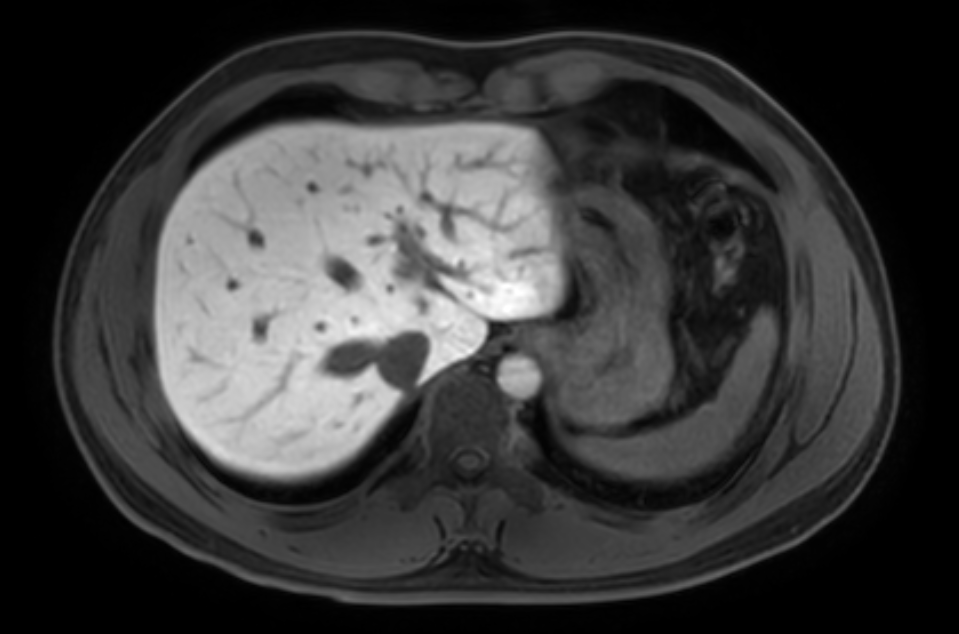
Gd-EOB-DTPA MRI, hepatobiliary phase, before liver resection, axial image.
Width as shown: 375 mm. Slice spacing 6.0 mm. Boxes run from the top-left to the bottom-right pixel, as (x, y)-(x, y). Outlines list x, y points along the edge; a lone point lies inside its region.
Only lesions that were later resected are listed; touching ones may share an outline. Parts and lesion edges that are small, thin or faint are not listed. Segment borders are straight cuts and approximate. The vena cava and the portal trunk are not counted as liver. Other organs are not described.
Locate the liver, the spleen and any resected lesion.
The liver is seen at (155, 123)-(563, 476). The spleen occupies outline (761, 312) (774, 319) (764, 385) (721, 451) (678, 474) (633, 474) (578, 453) (583, 436) (648, 436) (714, 402).